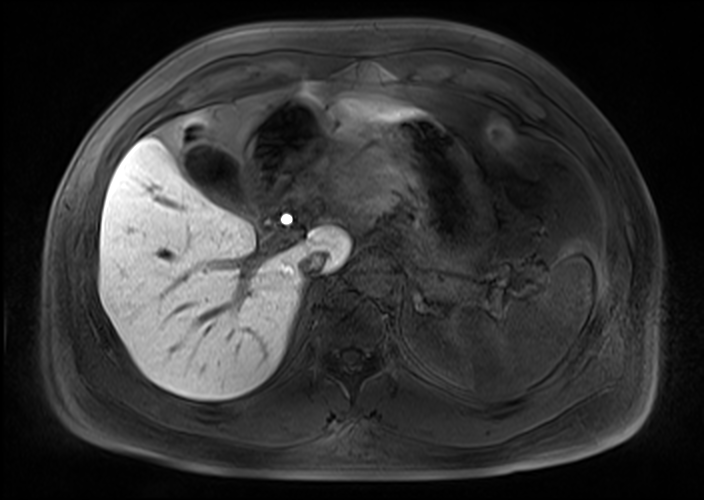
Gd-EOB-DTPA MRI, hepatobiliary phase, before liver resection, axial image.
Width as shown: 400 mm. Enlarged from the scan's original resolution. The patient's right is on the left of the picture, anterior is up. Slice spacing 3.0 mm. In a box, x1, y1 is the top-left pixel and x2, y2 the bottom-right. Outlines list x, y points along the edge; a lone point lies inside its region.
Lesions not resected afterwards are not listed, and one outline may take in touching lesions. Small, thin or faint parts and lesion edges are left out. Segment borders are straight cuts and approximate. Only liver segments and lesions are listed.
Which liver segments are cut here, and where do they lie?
Segment 1 lies at x1=292 y1=224 x2=351 y2=273. Segment 3 occupies x1=334 y1=98 x2=429 y2=123. Segment 5 is seen at outline 148,138 167,148 179,173 208,202 245,220 255,230 256,250 264,254 295,250 301,275 116,329 98,291 100,218 114,168 134,144. Segment 6 lies at outline 296,276 303,276 305,289 289,343 269,377 247,393 202,401 168,391 138,367 116,331.
No lesion that was later resected is cut by this slice.